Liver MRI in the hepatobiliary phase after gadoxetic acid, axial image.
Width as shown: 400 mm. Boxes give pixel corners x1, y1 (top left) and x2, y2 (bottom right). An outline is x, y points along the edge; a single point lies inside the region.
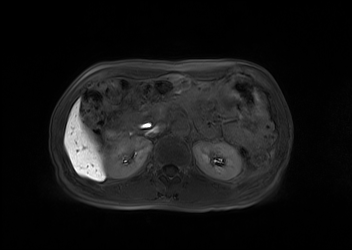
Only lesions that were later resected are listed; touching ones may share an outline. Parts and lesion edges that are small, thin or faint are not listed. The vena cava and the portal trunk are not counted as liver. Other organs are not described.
The liver occupies outline 79,98 79,114 90,143 100,157 105,173 105,179 103,180 95,180 88,176 79,174 74,168 67,153 65,146 66,128 71,111. The right paraspinal muscle group lies at (143, 188). The left paraspinal muscle group lies at (195, 190).
No resected lesion lies on this slice.